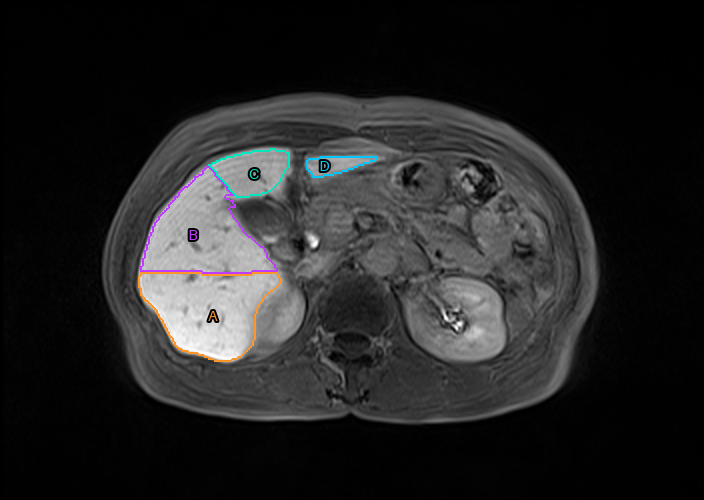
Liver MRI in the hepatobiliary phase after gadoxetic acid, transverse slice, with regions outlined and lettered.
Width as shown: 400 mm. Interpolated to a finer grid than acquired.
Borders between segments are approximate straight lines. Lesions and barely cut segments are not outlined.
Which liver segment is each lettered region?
A: segment VI
B: segment V
C: segment IV
D: segment III